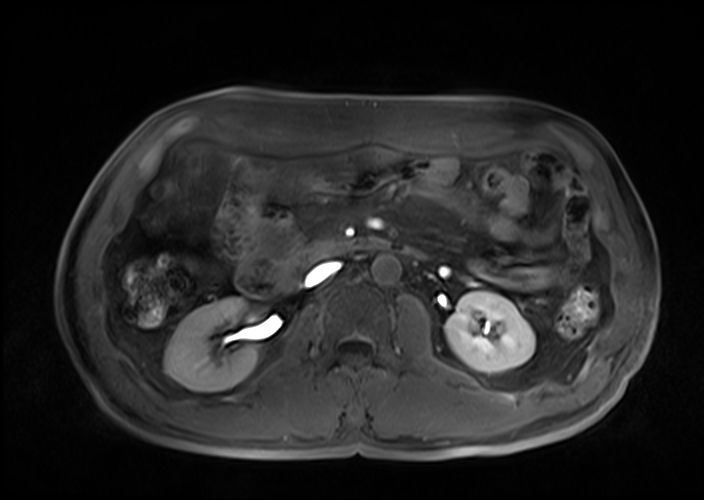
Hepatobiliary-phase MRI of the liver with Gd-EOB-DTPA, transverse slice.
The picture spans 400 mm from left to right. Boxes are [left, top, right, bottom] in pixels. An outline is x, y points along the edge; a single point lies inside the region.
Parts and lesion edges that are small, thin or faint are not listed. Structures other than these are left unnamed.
Right paraspinal musculature: (293, 406). The left paraspinal musculature is seen at [362, 376, 517, 437].